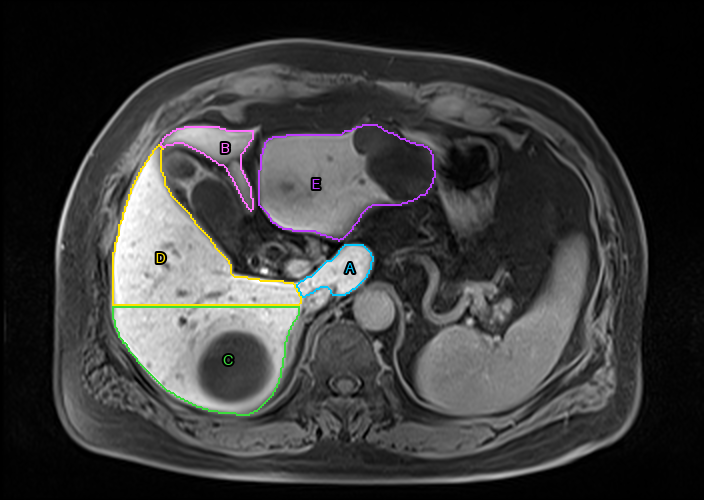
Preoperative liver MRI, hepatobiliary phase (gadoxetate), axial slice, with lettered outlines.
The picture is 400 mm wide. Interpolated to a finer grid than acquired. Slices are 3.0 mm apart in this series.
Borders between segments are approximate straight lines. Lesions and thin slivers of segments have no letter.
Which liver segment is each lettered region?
A: Couinaud segment I
B: Couinaud segment IV
C: Couinaud segment VI
D: Couinaud segment V
E: Couinaud segment III